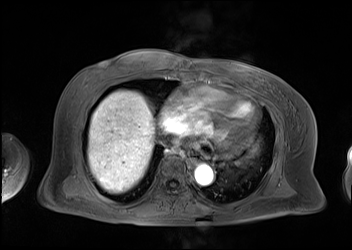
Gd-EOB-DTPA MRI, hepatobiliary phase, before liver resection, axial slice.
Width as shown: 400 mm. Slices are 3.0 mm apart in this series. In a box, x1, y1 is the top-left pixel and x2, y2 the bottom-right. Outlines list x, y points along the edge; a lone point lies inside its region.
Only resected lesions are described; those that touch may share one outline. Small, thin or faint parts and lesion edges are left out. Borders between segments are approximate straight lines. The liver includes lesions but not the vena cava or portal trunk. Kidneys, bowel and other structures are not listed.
Located structures:
- Liver: outline 117,91 131,91 132,93 138,94 144,99 151,118 151,148 144,170 137,178 126,188 111,190 101,185 91,171 89,131 97,109 107,97 116,93